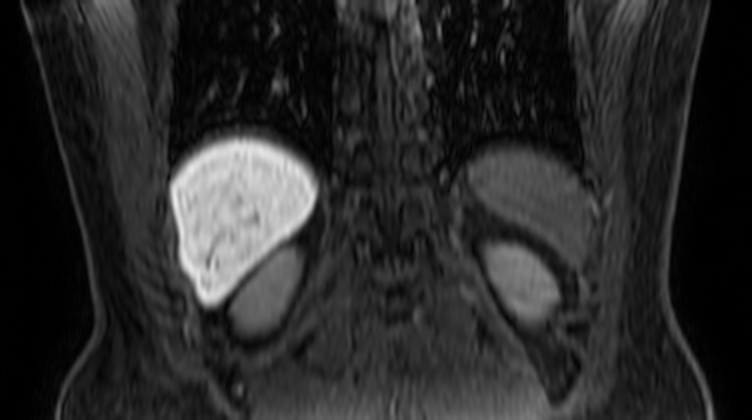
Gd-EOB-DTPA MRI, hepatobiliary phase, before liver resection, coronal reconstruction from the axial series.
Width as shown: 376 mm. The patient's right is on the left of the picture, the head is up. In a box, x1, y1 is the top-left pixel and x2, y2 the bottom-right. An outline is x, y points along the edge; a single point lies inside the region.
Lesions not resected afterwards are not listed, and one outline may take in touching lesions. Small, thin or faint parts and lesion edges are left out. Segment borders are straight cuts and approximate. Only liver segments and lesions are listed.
S6 lies at (227, 221). S7 lies at (233, 155).